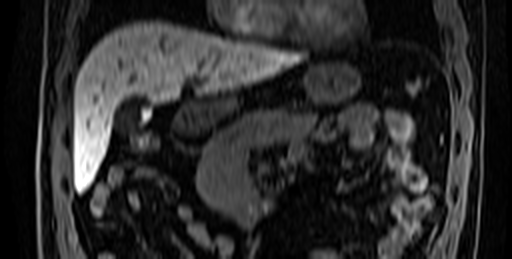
Preoperative liver MRI, hepatobiliary phase (gadoxetate), coronal reconstruction from the axial series.
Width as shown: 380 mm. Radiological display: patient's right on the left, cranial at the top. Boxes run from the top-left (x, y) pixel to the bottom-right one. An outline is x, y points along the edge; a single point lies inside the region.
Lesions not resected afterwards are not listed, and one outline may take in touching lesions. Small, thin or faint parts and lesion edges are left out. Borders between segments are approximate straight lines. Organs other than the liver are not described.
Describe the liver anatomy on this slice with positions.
Segment II (left lateral section, superior) is seen at outline 213,36 218,40 242,40 245,45 267,45 269,49 285,49 287,53 303,55 296,64 280,68 278,72 272,76 265,76 262,80 201,80 200,77 210,63. Segment III (left lateral section, inferior) lies at outline 204,81 251,81 251,83 239,84 236,88 223,88 220,92 199,92 198,90. Segment IV (left medial section) occupies outline 139,20 164,20 166,24 180,24 182,28 206,32 211,37 211,55 205,71 185,80 179,95 165,104 152,104 146,96 136,96 130,79 132,25. Segment V (right anterior section, inferior): outline 74,97 123,97 113,110 107,148 85,189 76,189 74,180. Segment VIII (right anterior section, superior) occupies outline 125,24 131,25 129,79 135,96 74,96 78,74 86,57 109,32 115,32.
This slice passes through no resected lesion.